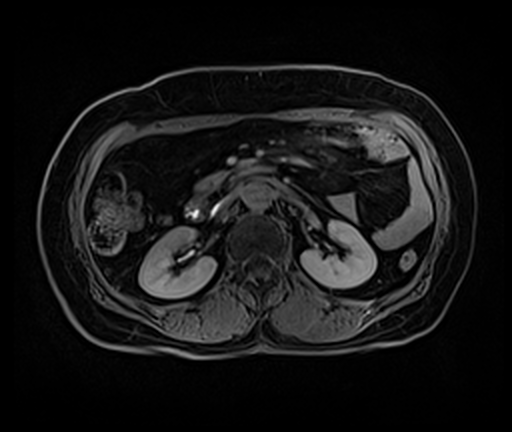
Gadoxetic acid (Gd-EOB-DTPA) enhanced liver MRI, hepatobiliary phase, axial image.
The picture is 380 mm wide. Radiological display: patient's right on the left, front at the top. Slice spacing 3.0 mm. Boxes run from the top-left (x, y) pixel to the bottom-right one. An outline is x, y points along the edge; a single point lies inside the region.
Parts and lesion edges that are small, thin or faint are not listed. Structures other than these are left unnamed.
Right paraspinal musculature: (162, 292) to (253, 341). The left paraspinal musculature lies at (266, 286) to (365, 339).